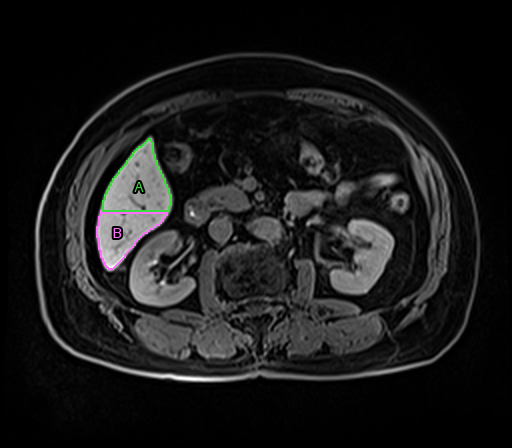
Liver MRI in the hepatobiliary phase after gadoxetic acid, transverse slice, with lettered outlines.
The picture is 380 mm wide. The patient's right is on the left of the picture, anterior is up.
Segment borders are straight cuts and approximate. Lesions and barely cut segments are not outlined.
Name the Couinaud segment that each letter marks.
A: segment 5
B: segment 6